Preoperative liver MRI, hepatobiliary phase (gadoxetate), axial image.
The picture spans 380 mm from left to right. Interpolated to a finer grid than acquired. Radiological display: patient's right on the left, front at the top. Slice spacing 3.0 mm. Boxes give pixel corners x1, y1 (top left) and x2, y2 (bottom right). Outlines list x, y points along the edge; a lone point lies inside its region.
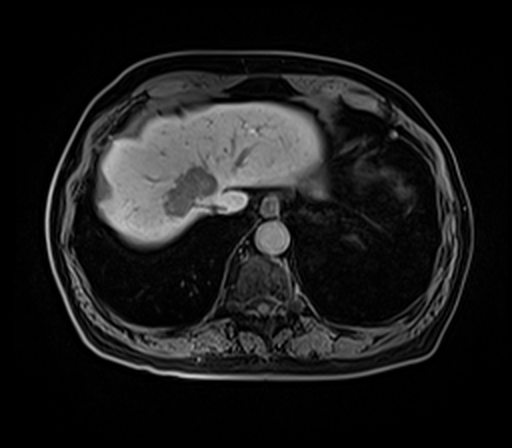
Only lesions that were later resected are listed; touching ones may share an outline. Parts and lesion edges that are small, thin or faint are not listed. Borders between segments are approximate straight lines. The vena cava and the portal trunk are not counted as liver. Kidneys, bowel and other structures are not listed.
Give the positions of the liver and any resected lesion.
The liver is seen at x1=98 y1=102 x2=325 y2=245. The hepatic lesion is seen at x1=164 y1=168 x2=219 y2=217, located in Couinaud segment VIII with extension into Couinaud segment IV, longest diameter 46 mm here, hypointense to the surrounding liver.